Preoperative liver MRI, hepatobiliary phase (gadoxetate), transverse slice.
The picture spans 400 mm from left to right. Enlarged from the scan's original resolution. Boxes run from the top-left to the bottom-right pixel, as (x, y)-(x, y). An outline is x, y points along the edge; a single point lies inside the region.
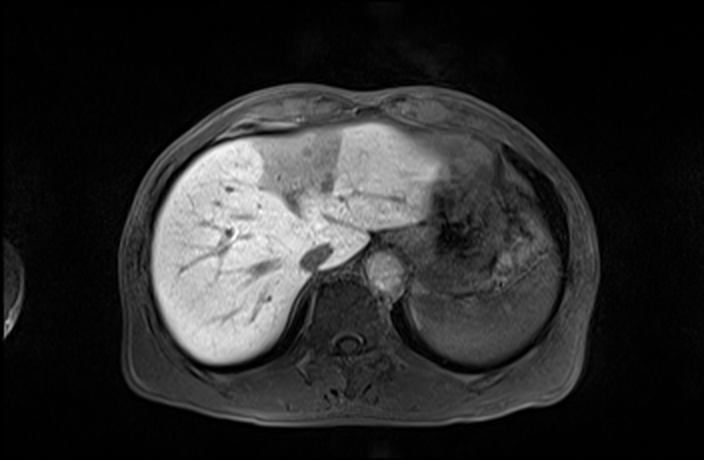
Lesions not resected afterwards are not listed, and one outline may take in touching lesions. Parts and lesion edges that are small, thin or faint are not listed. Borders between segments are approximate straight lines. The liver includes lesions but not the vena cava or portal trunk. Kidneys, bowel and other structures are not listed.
Liver: outline (366, 122) (399, 126) (443, 162) (429, 213) (409, 225) (370, 231) (369, 241) (357, 253) (327, 269) (318, 269) (318, 264) (332, 253) (329, 243) (306, 251) (297, 264) (305, 279) (291, 296) (277, 339) (267, 349) (233, 365) (206, 363) (194, 357) (164, 325) (152, 287) (154, 232) (174, 182) (202, 152) (234, 138) (283, 136). The spleen lies at outline (542, 266) (557, 274) (545, 313) (529, 335) (497, 355) (466, 357) (444, 351) (416, 319) (430, 308) (450, 314) (495, 308).
No resected lesion lies on this slice.